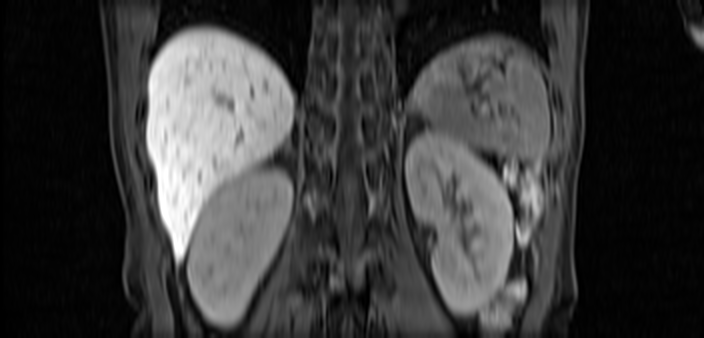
Preoperative liver MRI, hepatobiliary phase (gadoxetate), coronal reformatted image.
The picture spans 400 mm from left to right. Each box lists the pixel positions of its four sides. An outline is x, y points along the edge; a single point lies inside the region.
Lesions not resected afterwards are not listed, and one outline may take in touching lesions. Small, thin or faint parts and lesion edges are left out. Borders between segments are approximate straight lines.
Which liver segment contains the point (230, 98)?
Segment 7.
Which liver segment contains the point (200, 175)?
Segment 6.
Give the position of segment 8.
Outline (171, 37) (175, 37) (175, 152) (149, 153) (146, 141) (150, 109) (148, 80) (156, 54).
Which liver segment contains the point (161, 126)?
Segment 8.
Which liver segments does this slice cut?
Segments 5, 6, 7 and 8.
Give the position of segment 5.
Outline (151, 153) (177, 154) (177, 257) (181, 259) (180, 263) (174, 262) (170, 233) (160, 215) (158, 180) (154, 165) (150, 162).